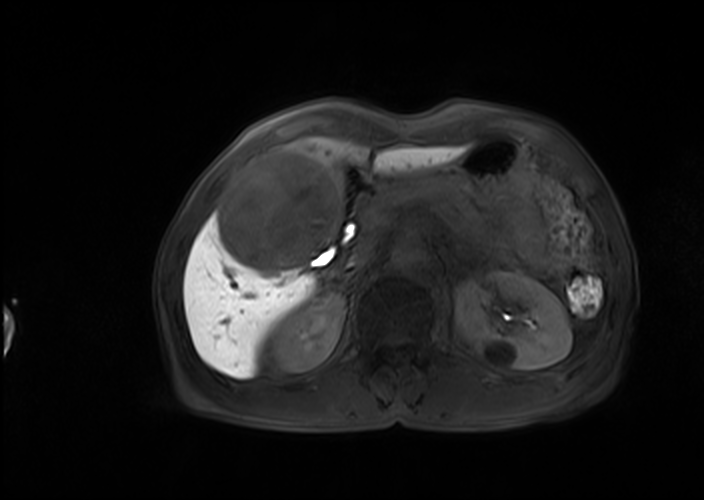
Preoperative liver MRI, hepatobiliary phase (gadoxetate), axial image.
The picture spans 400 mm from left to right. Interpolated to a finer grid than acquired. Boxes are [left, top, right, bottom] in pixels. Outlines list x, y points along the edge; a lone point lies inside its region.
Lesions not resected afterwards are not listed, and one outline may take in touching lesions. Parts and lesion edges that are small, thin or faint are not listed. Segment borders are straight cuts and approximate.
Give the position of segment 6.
Outline 308,282 309,291 305,297 284,311 257,344 255,367 249,377 224,373 198,353 188,320.
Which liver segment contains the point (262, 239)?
Segment 5.
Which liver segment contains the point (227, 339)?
Segment 6.
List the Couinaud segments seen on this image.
Segments 3, 4, 5 and 6.
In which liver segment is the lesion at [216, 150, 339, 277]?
Segment 5 with extension into segment 4.
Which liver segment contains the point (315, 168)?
Segment 4.